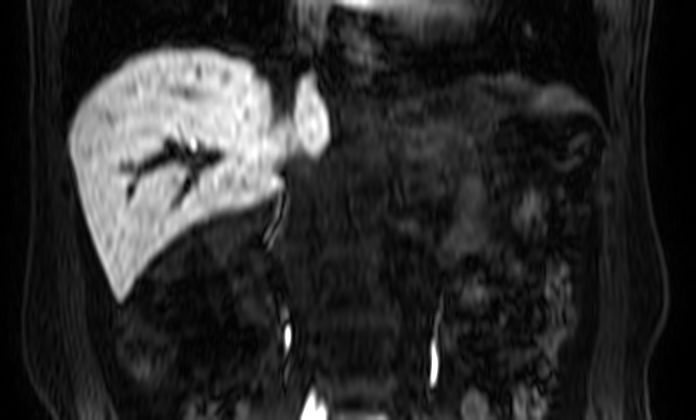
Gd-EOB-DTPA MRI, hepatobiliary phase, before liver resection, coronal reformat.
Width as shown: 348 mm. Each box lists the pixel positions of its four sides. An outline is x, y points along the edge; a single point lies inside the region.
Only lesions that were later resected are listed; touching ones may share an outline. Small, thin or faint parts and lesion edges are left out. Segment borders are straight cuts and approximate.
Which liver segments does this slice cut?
S1, S5 and S8.
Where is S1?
Outline (309, 72) (325, 101) (333, 146) (316, 163) (298, 162) (312, 155) (277, 155) (273, 162) (279, 166) (265, 167) (252, 150) (254, 141) (273, 112) (281, 113) (278, 120) (294, 118) (294, 77).
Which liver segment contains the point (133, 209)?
S5.
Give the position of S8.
left=70, top=44, right=279, bottom=147.